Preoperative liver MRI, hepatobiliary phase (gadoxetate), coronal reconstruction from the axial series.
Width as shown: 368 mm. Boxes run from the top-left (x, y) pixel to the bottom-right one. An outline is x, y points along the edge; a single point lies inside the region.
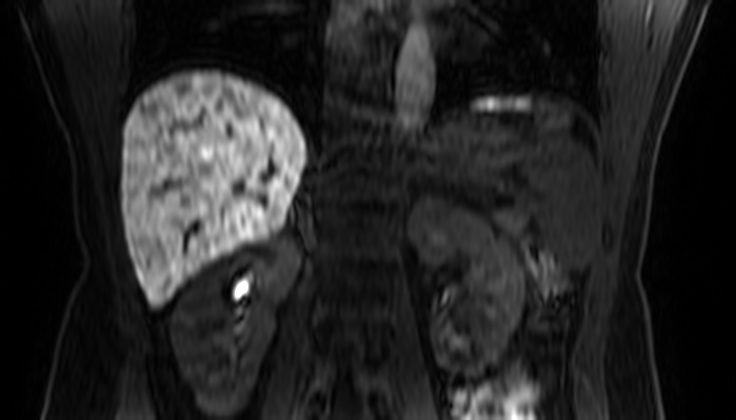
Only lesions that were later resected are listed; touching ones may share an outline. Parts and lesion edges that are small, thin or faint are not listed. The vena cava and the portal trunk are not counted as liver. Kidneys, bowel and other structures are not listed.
{"liver": "outline 205,68 244,76 251,84 268,88 278,96 305,137 301,145 305,149 305,166 280,231 203,263 173,285 164,307 153,307 132,270 128,245 124,242 120,190 124,129 130,109 151,84 and outline 505,92 511,96 524,96 525,104 529,96 538,96 541,92 566,96 571,102 565,106 577,109 571,113 573,126 559,127 556,131 535,127 530,113 538,112 538,107 513,111 510,115 470,110 478,106 474,101 481,96 502,96", "spleen": "outline 543,132 566,136 588,148 599,177 597,186 603,189 597,193 595,205 603,222 597,225 599,238 584,267 571,267 544,230 542,217 552,197 543,195 528,174 548,142 536,138", "liver lesion": "outline 541,92 556,92 559,96 566,96 571,101 565,106 577,109 571,113 572,127 559,127 556,131 547,131 544,127 534,126 530,113 538,112 540,109 531,107 528,97 538,96; 27 mm across on this slice; hypointense relative to the liver"}